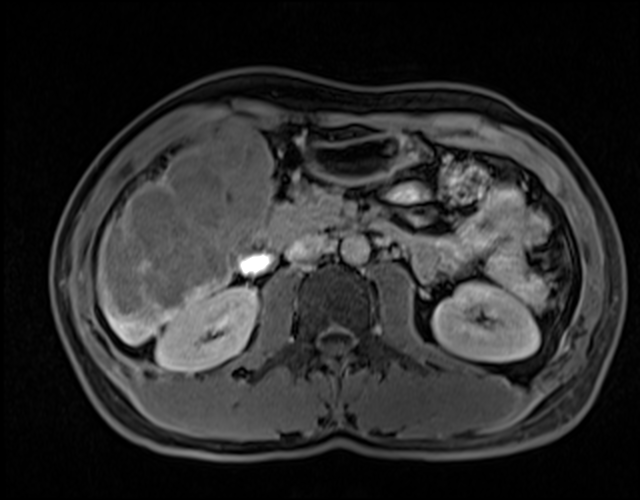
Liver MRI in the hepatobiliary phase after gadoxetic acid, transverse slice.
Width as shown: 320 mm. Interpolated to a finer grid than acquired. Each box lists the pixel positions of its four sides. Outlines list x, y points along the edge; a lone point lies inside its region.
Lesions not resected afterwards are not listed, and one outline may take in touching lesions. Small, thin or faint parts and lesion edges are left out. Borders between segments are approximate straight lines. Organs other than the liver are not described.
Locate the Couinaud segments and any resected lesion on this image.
Segment V (right anterior section, inferior) lies at (188, 228). Segment VI (right posterior section, inferior) lies at (135, 312). The lesion lies at left=98, top=118, right=277, bottom=327, in segment V with extension into segment VI, longest diameter 120 mm here, darker than the surrounding parenchyma.